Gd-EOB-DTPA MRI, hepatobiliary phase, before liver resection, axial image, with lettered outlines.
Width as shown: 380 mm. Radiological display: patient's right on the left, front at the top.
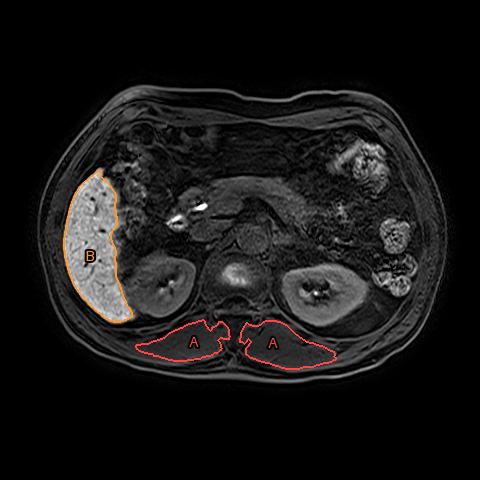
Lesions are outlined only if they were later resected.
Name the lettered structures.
A: paraspinal muscle group (erector spinae)
B: liver